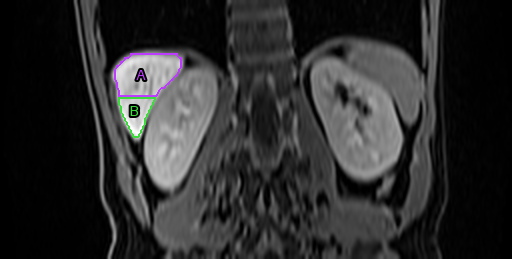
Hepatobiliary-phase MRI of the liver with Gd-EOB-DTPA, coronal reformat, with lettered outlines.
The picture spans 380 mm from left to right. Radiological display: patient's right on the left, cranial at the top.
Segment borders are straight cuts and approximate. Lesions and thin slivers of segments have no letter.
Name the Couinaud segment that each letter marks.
A: Couinaud segment VII
B: Couinaud segment VI